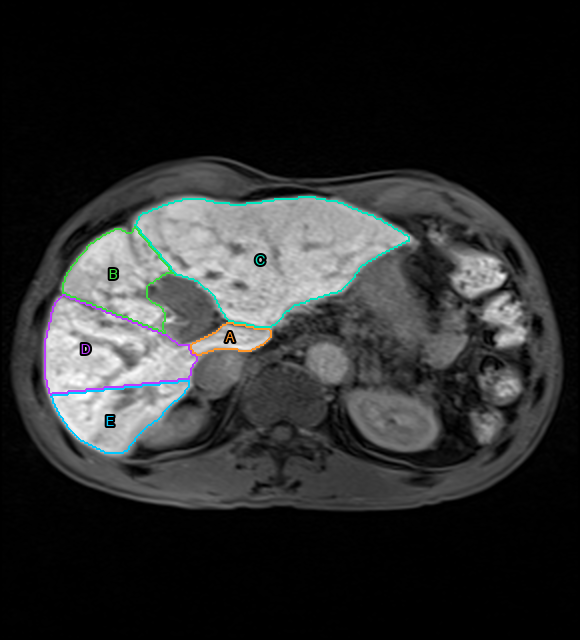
Preoperative liver MRI, hepatobiliary phase (gadoxetate), axial slice, with lettered outlines.
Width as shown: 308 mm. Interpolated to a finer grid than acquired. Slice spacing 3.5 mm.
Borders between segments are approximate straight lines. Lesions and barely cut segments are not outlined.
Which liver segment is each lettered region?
A: S1
B: S4
C: S2
D: S8
E: S7